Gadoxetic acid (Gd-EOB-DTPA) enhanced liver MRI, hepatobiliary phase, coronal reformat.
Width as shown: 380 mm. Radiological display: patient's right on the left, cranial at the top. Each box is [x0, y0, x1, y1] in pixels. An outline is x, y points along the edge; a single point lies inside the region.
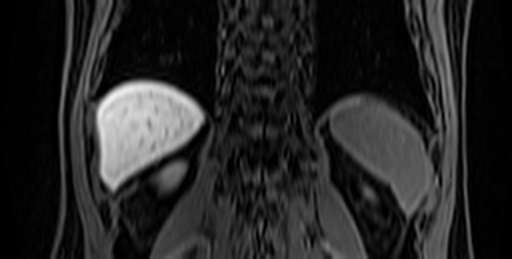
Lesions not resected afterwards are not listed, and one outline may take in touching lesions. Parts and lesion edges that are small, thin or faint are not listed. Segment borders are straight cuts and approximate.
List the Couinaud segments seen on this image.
Segments VI and VII.
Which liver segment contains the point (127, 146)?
Segment VI.
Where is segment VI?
[98, 121, 199, 189].